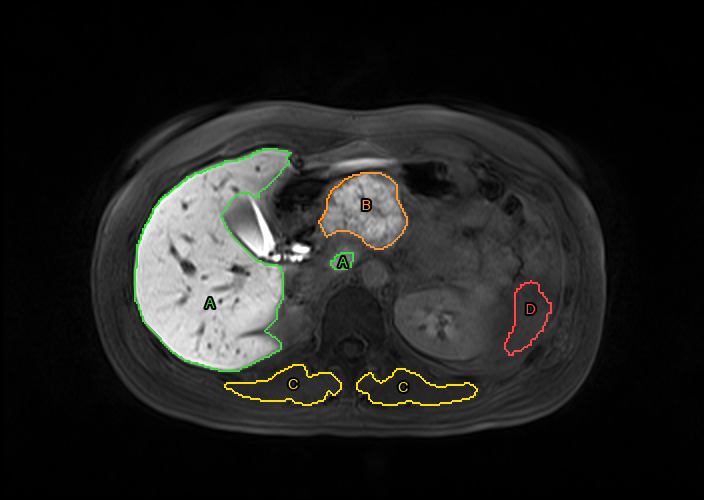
Hepatobiliary-phase MRI of the liver with Gd-EOB-DTPA, axial image, with lettered outlines.
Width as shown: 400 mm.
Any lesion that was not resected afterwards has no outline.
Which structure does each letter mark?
A: liver
B: hepatic lesion (later resected)
C: paraspinal muscle group
D: spleen